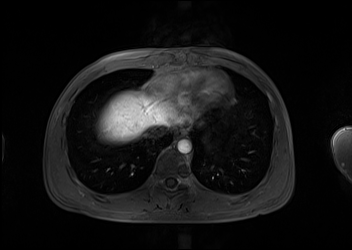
Liver MRI in the hepatobiliary phase after gadoxetic acid, axial slice.
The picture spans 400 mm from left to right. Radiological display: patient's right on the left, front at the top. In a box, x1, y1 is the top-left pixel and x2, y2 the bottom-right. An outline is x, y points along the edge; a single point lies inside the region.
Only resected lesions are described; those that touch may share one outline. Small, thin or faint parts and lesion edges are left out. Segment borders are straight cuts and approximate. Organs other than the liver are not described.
{"Couinaud segment II": "x1=161 y1=103 x2=189 y2=127", "Couinaud segment IV": "outline 124,92 143,92 163,103 161,122 146,126 137,120 132,114 128,112 112,97", "Couinaud segment VIII": "outline 111,98 123,107 137,121 145,126 141,132 122,142 103,141 100,138 97,132 97,119 103,107"}
This slice passes through no resected lesion.